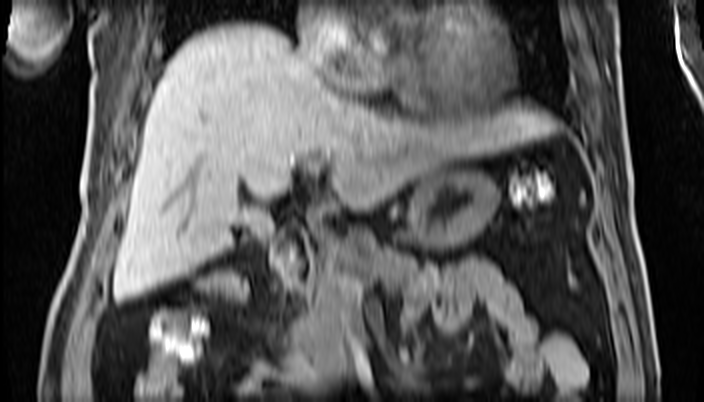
Gd-EOB-DTPA MRI, hepatobiliary phase, before liver resection, coronal reconstruction from the axial series.
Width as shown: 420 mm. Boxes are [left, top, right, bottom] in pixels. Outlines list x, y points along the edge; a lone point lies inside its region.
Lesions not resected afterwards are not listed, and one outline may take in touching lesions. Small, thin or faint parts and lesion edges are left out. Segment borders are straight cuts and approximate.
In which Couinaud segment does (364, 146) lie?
Segment II.
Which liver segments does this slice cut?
Segments II, III, IV, V and VIII.
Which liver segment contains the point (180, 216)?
Segment V.
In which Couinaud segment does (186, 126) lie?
Segment VIII.
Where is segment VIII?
Outline 207,30 239,31 229,38 243,46 237,53 251,74 245,74 233,86 243,109 234,110 225,119 229,126 247,126 239,139 251,152 253,164 139,165 144,126 156,86 182,46.